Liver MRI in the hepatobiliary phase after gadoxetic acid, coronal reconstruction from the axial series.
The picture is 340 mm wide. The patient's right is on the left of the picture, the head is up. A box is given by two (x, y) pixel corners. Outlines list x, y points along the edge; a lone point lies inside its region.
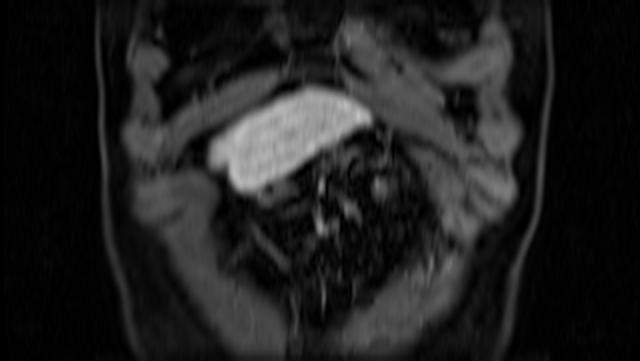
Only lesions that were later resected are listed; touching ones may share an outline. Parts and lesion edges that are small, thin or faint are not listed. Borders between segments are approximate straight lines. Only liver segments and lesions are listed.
S2: (248, 90)-(367, 123). S3: (228, 124)-(353, 191). S4 occupies outline (243, 118) (247, 119) (247, 123) (243, 125) (242, 129) (237, 131) (233, 145) (229, 148) (227, 162) (215, 163) (212, 156) (214, 142) (218, 141) (221, 135) (226, 135) (229, 130) (232, 130) (235, 124) (240, 124).
No lesion that was later resected is cut by this slice.